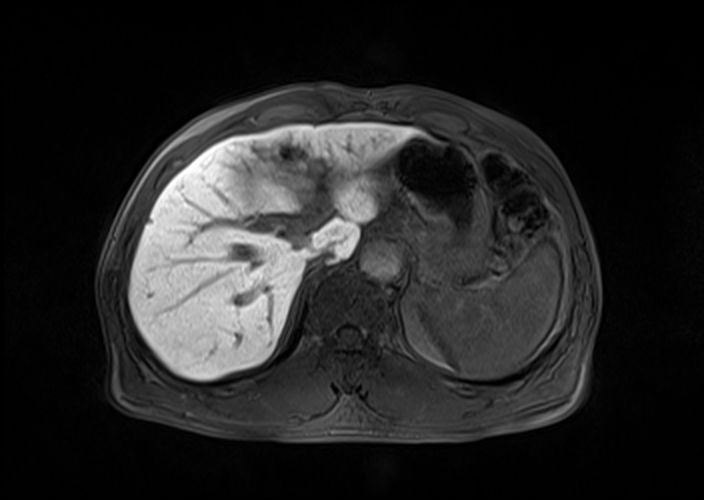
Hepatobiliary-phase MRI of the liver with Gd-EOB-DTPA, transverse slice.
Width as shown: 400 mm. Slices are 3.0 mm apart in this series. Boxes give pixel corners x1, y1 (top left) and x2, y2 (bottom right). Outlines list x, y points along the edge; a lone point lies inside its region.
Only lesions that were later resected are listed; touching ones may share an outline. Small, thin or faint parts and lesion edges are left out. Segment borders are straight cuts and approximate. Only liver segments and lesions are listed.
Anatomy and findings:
- Segment 1: (342, 234)
- Segment 3: (355, 143) and (354, 200)
- Segment 4: (231, 164)
- Segment 7: (206, 315)
- Segment 8: (193, 214)
This slice passes through no resected lesion.